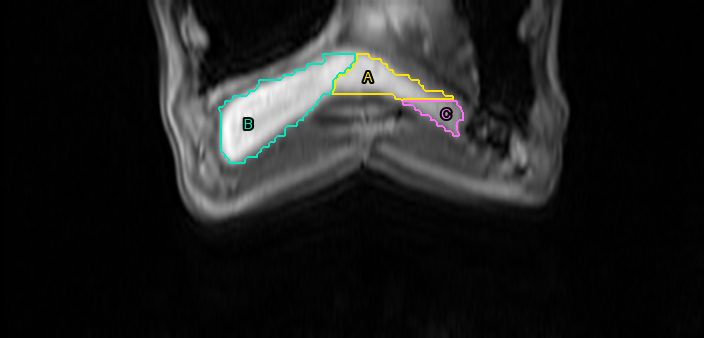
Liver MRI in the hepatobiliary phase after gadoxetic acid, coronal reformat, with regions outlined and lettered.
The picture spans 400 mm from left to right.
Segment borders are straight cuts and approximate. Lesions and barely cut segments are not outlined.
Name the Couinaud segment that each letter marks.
A: segment 2
B: segment 4
C: segment 3